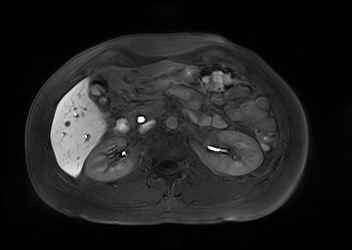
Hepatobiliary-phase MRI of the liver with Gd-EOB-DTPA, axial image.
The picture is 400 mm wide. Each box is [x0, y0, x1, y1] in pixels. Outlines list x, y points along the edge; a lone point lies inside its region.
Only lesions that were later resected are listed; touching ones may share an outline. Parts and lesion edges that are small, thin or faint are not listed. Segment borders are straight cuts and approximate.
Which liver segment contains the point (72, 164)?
Segment VI.
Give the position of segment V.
Outline 87,77 89,97 100,113 104,123 103,131 90,149 56,157 51,141 51,128 57,104 76,84.
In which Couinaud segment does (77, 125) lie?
Segment V.
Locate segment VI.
Outline 91,149 82,163 80,170 76,175 72,175 65,170 64,170 59,165 56,158 58,157 61,157 62,156 65,156 66,155 69,155 70,154 73,154 82,151 86,151.
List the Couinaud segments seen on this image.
Segments V and VI.